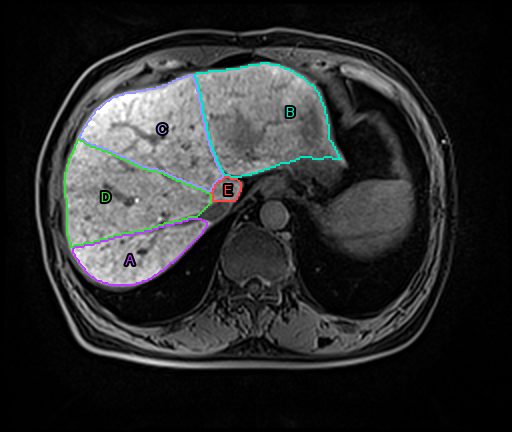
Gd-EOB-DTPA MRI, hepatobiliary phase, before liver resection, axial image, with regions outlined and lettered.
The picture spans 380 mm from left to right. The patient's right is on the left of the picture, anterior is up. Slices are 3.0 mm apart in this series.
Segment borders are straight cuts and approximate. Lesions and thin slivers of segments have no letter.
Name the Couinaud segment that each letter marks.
A: segment 7
B: segment 2
C: segment 4
D: segment 8
E: segment 1